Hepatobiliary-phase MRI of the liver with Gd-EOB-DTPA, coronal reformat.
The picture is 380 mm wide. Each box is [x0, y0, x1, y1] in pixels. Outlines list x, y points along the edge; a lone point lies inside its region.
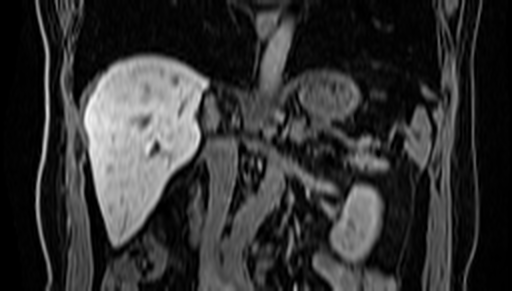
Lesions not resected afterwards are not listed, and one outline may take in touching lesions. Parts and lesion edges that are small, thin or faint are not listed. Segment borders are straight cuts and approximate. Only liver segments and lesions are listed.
{"Couinaud segment VI": "[84, 109, 199, 246]", "Couinaud segment VII": "[88, 57, 205, 108]"}